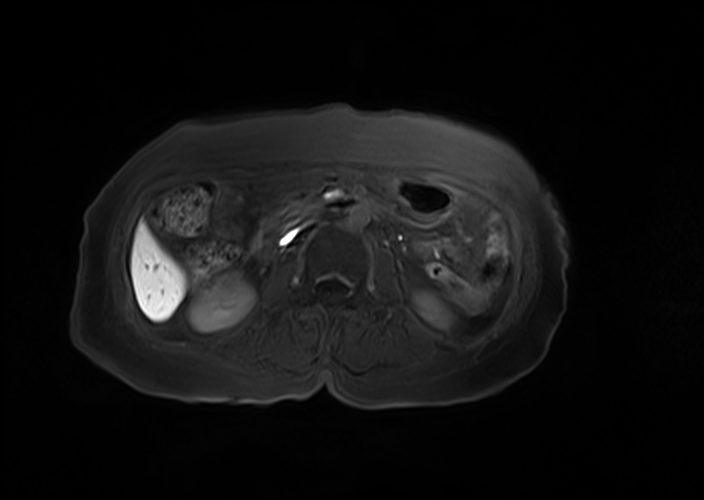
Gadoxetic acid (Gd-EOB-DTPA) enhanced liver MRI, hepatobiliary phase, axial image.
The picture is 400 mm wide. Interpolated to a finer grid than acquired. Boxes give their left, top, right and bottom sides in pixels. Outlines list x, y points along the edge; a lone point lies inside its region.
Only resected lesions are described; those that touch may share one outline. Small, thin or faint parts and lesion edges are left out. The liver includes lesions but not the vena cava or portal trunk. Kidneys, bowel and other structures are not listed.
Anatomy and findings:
- Liver: left=132, top=218, right=185, bottom=321
- Right back muscle group (paraspinal): (254, 344)
- Left back muscle group (paraspinal): (362, 349)
No resected lesion lies on this slice.